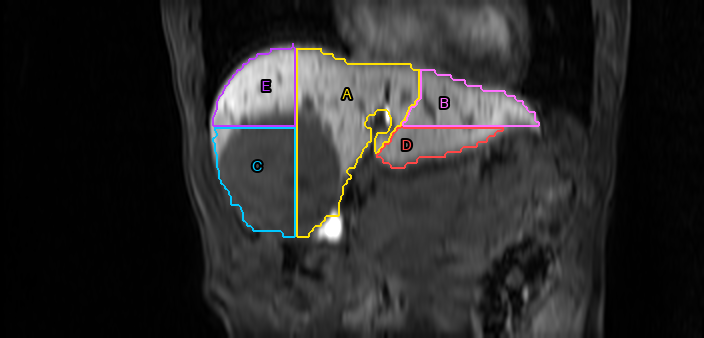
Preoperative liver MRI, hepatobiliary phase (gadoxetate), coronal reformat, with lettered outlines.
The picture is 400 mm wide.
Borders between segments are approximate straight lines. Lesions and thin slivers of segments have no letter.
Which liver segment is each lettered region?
A: segment IV (left medial section)
B: segment II (left lateral section, superior)
C: segment V (right anterior section, inferior)
D: segment III (left lateral section, inferior)
E: segment VIII (right anterior section, superior)